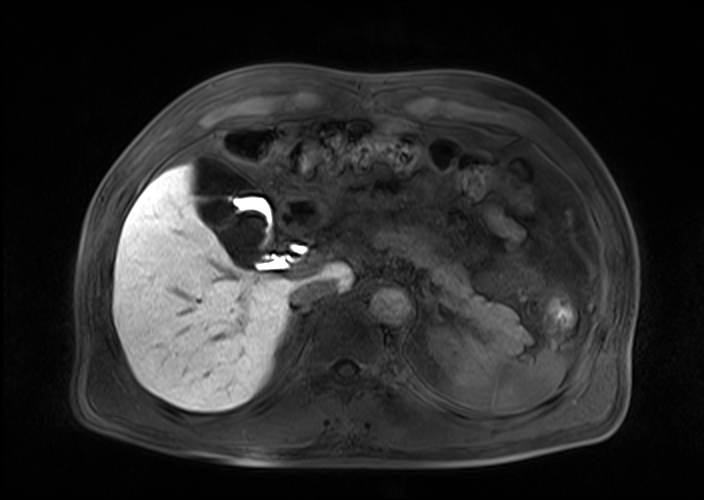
Gd-EOB-DTPA MRI, hepatobiliary phase, before liver resection, axial image.
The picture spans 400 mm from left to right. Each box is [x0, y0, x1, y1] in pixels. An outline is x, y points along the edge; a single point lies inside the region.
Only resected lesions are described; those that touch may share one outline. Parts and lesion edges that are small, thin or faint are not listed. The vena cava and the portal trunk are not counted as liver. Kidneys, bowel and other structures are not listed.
Findings:
- Liver: outline 176,168 189,170 189,191 195,213 213,232 238,270 292,284 321,274 326,266 336,262 351,270 347,291 338,291 338,284 333,279 314,279 287,294 287,317 263,383 249,399 229,409 186,409 144,387 128,361 114,323 114,268 126,218 144,190 156,178
- Spleen: [492, 350, 565, 409]
No resected lesion lies on this slice.